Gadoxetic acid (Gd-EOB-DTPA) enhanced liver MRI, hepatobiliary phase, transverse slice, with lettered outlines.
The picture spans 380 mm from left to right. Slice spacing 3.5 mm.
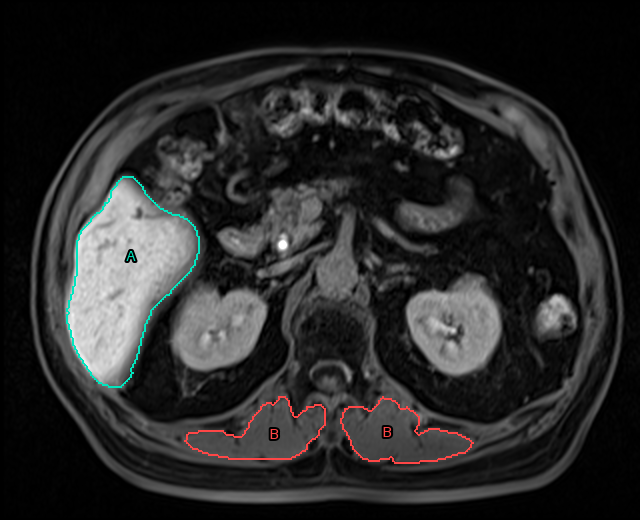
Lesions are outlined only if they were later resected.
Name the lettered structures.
A: liver
B: paraspinal muscle group (erector spinae)